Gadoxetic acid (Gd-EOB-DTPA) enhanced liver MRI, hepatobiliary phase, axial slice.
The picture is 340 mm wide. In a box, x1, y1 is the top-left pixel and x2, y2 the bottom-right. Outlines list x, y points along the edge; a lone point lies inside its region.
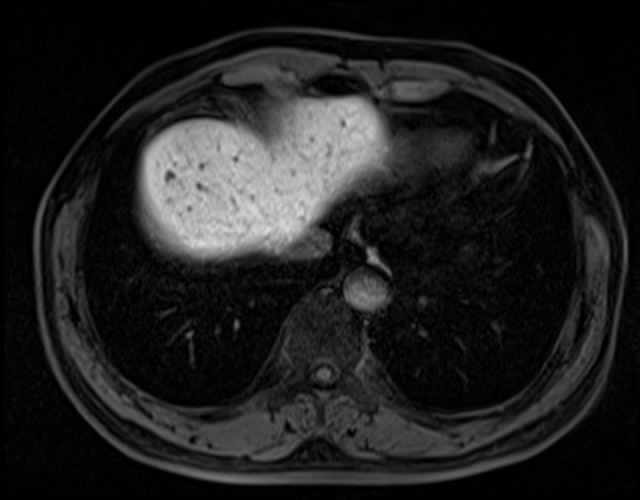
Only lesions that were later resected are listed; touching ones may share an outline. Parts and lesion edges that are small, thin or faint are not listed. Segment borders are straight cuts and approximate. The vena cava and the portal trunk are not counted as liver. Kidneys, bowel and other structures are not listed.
The liver lies at x1=136 y1=96 x2=385 y2=259.